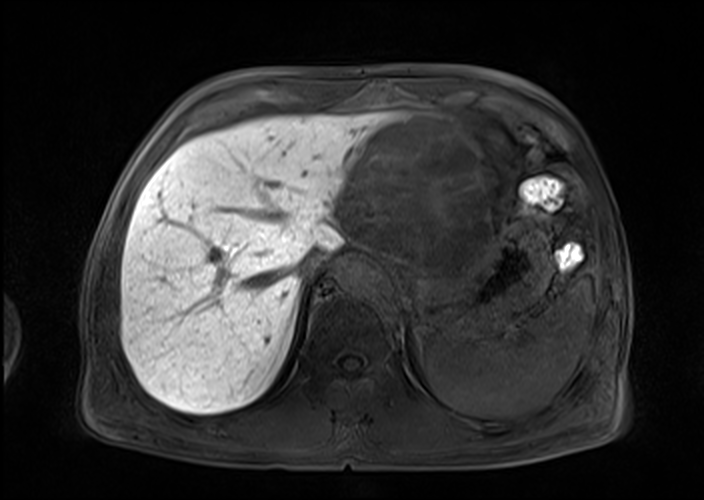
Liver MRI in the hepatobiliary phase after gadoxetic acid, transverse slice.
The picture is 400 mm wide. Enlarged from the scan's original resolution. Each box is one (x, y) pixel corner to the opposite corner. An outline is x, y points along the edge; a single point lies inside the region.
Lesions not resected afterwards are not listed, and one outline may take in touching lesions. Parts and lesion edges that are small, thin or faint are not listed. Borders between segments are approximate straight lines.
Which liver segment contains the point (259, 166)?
Segment 4.
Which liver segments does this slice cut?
Segments 1, 2, 4, 7 and 8.
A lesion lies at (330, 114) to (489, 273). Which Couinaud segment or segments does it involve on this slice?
Segment 2.
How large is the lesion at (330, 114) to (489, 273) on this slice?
About 95 mm.
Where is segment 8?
Outline 158,164 291,238 307,251 299,263 285,273 120,307 118,282 130,212.
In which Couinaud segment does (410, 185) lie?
Segment 2.
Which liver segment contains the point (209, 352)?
Segment 7.
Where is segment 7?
Outline 286,272 293,272 299,278 299,313 277,375 259,397 223,413 196,415 164,405 138,383 120,345 118,308.
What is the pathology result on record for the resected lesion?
Hepatocellular carcinoma.